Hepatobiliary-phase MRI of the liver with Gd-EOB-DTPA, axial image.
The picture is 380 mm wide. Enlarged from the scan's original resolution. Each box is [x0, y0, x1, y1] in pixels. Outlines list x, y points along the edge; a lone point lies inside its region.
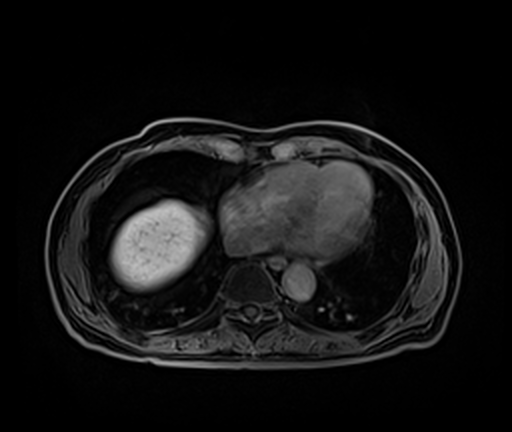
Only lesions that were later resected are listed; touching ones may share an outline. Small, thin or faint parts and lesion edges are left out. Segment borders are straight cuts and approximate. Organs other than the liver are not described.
{"segment VII (right posterior section, superior)": "outline 114,254 193,255 181,271 165,281 149,287 134,287 118,275 112,259", "segment VIII (right anterior section, superior)": "outline 162,202 173,202 184,212 197,218 203,226 203,239 195,253 114,253 114,242 122,226 138,212 153,208"}
No resected lesion lies on this slice.